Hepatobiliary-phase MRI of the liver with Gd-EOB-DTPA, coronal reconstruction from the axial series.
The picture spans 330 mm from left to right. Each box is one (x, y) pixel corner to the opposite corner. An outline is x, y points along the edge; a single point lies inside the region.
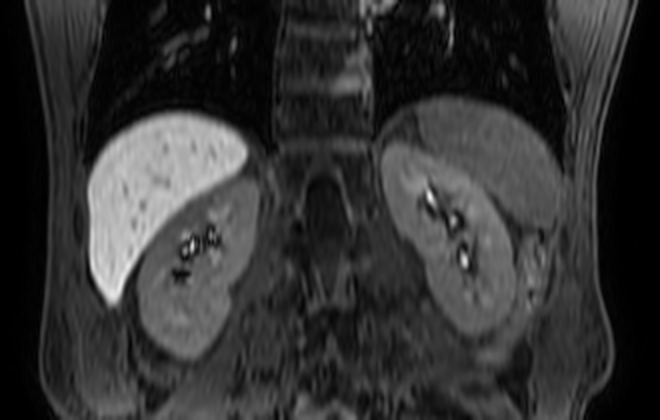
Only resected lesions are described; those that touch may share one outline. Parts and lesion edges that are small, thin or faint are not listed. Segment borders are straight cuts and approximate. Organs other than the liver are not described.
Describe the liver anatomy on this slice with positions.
Segment VI (right posterior section, inferior) lies at outline 91,180 219,182 187,199 163,221 131,265 117,298 107,299 90,262. Segment VII (right posterior section, superior): (92, 112) to (245, 179).